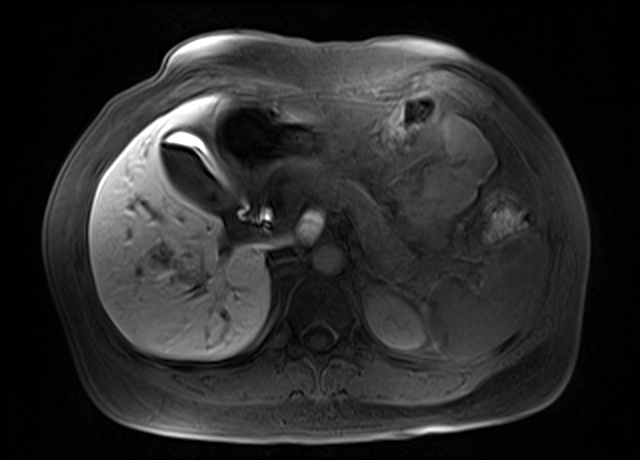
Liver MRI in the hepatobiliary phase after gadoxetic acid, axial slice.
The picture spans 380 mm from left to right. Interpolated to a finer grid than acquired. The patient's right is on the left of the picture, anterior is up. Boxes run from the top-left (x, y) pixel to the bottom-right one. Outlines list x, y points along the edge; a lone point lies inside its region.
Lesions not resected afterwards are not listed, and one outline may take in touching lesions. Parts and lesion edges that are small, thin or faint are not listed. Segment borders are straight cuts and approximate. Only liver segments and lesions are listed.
Segment I (caudate lobe) occupies outline 308,212 315,212 321,216 321,229 311,241 304,239 298,233 300,222. Segment IV (left medial section) lies at outline 202,98 209,98 211,101 195,119 185,123 178,123 165,129 154,127 158,120 165,118 180,106 194,100 201,100. Segment V (right anterior section, inferior) occupies outline 148,128 161,130 155,141 169,185 186,202 219,220 219,259 227,260 238,248 251,248 261,256 263,275 196,271 155,263 92,265 88,228 96,190 120,154. Segment VI (right posterior section, inferior) lies at outline 96,264 155,264 196,272 265,276 267,311 255,335 229,355 170,357 154,353 132,343 108,315 94,279 92,266. Lesion: outline 162,242 167,242 168,246 178,252 193,250 201,258 201,275 197,283 189,289 166,289 146,275 142,260 154,246, in segments V and VI, measuring 36 mm on this slice.